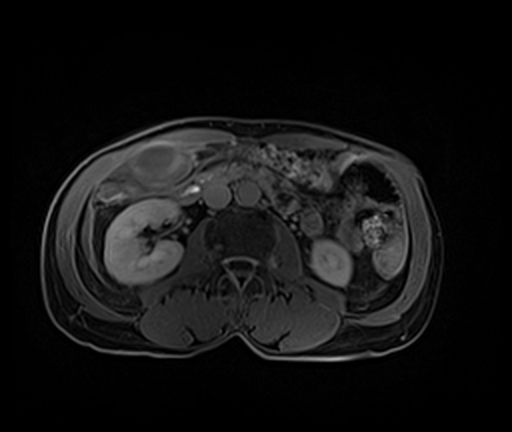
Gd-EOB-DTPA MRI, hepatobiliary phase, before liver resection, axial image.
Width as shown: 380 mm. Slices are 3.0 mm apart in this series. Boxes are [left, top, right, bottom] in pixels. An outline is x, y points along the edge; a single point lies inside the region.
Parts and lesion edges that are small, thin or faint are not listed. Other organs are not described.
The right paraspinal muscle group is seen at [140, 290, 233, 347]. Left paraspinal muscle group: [248, 292, 339, 351].